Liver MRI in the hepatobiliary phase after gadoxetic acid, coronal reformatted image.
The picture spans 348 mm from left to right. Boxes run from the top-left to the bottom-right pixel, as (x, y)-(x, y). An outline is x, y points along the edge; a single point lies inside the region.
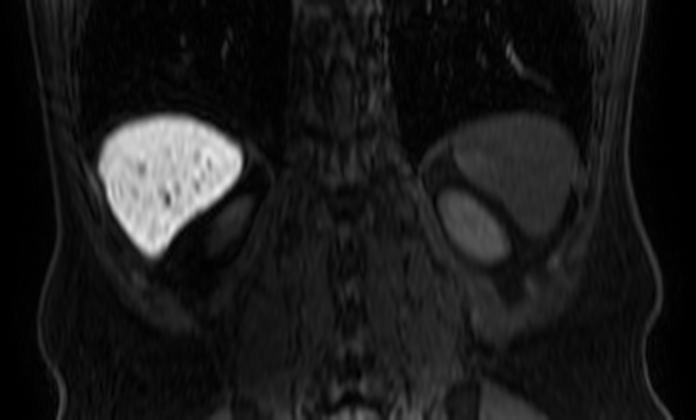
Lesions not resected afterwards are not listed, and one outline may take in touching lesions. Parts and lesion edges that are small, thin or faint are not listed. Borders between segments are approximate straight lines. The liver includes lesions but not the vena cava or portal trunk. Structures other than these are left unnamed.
Liver: (96, 116)-(247, 263). The spleen occupies (454, 116)-(573, 235).
No resected lesion lies on this slice.